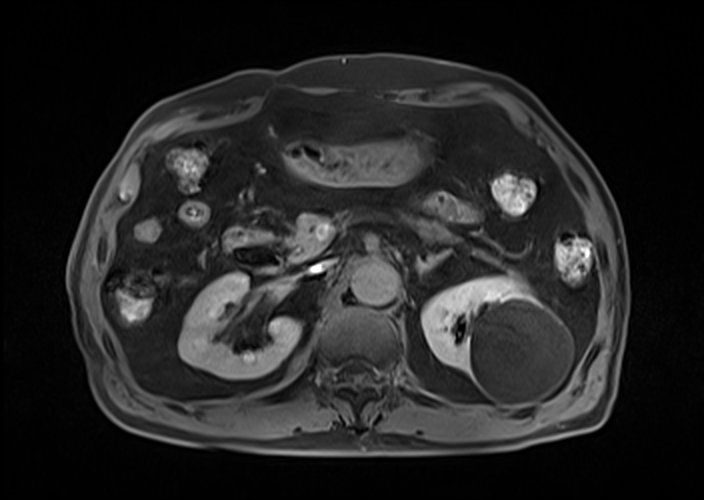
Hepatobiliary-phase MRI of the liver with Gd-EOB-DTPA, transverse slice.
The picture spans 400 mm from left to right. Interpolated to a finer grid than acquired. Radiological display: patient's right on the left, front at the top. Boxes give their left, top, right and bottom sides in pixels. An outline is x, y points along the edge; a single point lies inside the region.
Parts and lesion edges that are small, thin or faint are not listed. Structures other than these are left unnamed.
Right paraspinal muscle group: outline (304, 396) (313, 398) (322, 410) (333, 410) (338, 402) (345, 402) (355, 423) (348, 427) (336, 419) (329, 431) (302, 431) (298, 425) (293, 435) (281, 437) (202, 427) (208, 410) (261, 412). The left paraspinal muscle group occupies outline (398, 398) (415, 400) (452, 418) (499, 416) (502, 420) (529, 421) (511, 433) (465, 441) (424, 439) (419, 429) (413, 435) (376, 431) (382, 419) (379, 413) (369, 427) (364, 423) (366, 404) (393, 412).